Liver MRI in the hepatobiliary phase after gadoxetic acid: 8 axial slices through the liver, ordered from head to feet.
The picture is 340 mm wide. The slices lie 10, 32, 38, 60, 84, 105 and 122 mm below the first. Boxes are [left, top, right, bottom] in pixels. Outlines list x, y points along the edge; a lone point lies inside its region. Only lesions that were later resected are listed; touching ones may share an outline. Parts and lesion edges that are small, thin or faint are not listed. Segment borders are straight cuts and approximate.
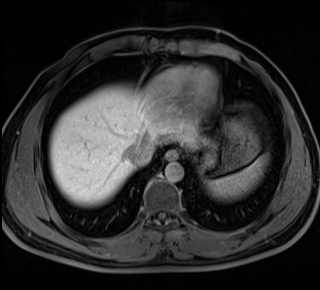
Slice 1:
Shows segments II, IV, VII and VIII.
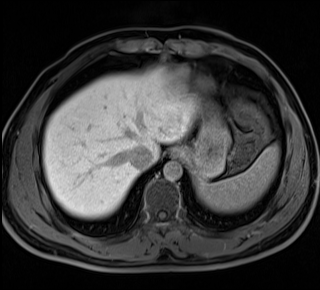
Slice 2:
Shows segments I, II, IV, VII and VIII.
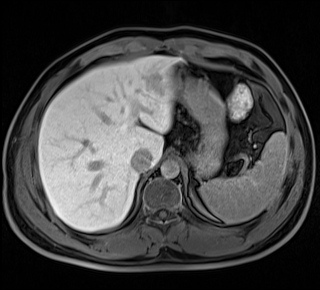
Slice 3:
Shows segments I, II, IV, VII and VIII. Liver lesion at [142, 71, 164, 97], located in segment II, longest diameter 32 mm here.
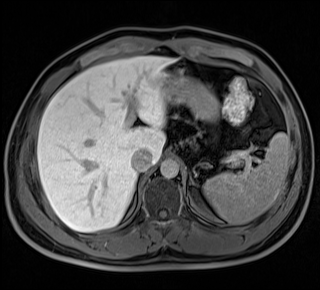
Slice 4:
Shows segments I, II, IV, VII and VIII. Liver lesion at [148, 74, 162, 89], lying in segment II, measuring 18 mm on this slice.
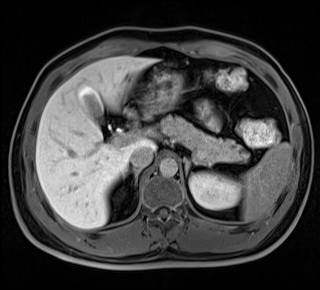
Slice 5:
Shows segments I, III, IV, V and VI.
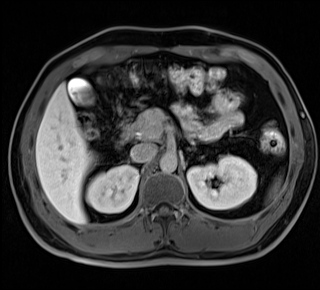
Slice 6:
Shows segments V and VI.
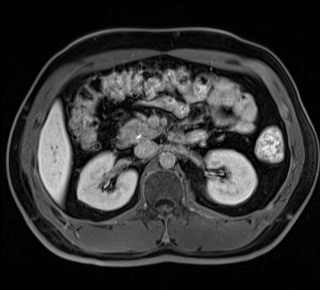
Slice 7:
Shows the liver.
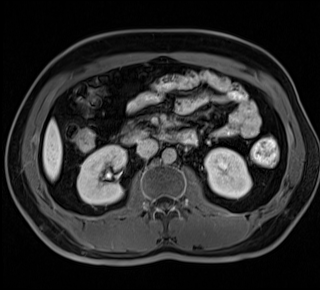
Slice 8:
Shows the liver.
Impression: liver lesion in segment II, up to 32 mm across; later resected. Pathology after resection: hepatocellular carcinoma.